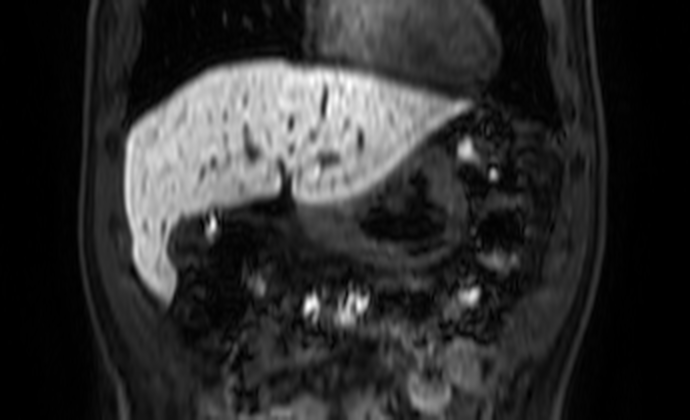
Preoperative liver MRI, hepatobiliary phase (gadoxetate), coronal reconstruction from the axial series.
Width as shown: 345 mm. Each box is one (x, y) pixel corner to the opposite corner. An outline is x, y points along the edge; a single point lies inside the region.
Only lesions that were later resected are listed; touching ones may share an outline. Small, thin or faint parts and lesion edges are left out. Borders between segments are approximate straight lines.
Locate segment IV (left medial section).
Outline 253,60 280,60 291,68 323,68 317,110 289,167 281,169 281,186 274,195 259,195 244,203 205,207 200,211 198,141 208,72 229,64 250,64.
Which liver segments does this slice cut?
Segments II, III, IV, V and VIII.
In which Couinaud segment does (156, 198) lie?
Segment V (right anterior section, inferior).
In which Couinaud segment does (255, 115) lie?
Segment IV (left medial section).